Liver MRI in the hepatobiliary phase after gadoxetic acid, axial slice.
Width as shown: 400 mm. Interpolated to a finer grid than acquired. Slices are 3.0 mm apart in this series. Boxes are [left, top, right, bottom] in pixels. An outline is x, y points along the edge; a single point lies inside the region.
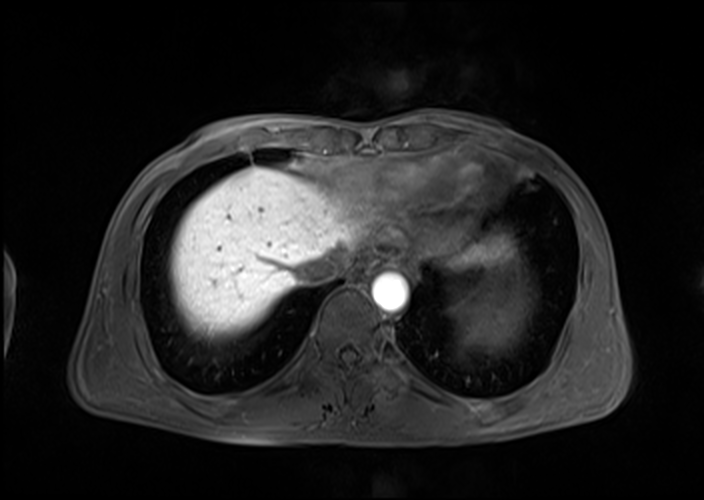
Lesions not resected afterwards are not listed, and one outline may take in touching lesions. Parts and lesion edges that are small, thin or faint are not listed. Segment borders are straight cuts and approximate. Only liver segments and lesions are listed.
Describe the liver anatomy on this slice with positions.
Segment II lies at outline 348,216 354,220 357,220 358,222 361,222 367,230 363,234 363,237 359,240 359,243 356,243 355,245 344,245 344,234 346,233 346,222 348,221. Segment IV occupies outline 272,168 315,182 345,210 343,245 323,255 318,253. Segment VII occupies outline 172,266 291,276 293,285 253,323 233,333 204,333 182,311 184,306 178,297. Segment VIII lies at outline 246,166 271,168 319,257 298,263 291,275 172,265 174,234 188,206 204,190.
No lesion that was later resected is cut by this slice.